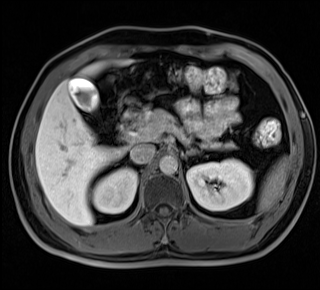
Gd-EOB-DTPA MRI, hepatobiliary phase, before liver resection, axial slice.
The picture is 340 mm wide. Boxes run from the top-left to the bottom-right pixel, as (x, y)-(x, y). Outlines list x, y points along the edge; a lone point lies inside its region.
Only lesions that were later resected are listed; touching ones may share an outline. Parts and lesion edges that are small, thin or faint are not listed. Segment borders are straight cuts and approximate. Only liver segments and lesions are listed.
Segment IV is seen at (93, 69). Segment V: outline (63, 82) (66, 84) (69, 98) (92, 138) (93, 144) (109, 151) (111, 154) (108, 157) (36, 152) (36, 141) (44, 111) (52, 94). Segment VI occupies outline (36, 153) (107, 158) (106, 161) (91, 176) (85, 190) (85, 202) (91, 216) (91, 223) (86, 225) (73, 223) (55, 209) (46, 195) (40, 180) (36, 164).
No resected lesion lies on this slice.